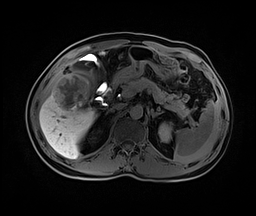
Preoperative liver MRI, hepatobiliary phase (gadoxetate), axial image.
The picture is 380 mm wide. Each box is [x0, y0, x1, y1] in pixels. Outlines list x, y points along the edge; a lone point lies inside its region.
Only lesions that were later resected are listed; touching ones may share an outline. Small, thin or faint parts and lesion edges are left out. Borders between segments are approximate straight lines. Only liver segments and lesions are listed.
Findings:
- Segment V (right anterior section, inferior): outline 75,71 86,72 93,78 94,91 90,99 90,104 92,109 96,110 97,114 94,116 39,116 39,109 49,98 51,91 54,86 54,83 63,74
- Segment VI (right posterior section, inferior): outline 75,116 95,116 95,117 89,125 83,136 76,142 76,149 79,152 78,156 76,158 69,158 61,155 49,144 47,141 47,138 41,130 39,117
- Focal liver lesion: outline 65,75 75,75 89,86 90,99 82,108 72,110 65,109 58,105 56,105 53,99 52,90 58,79; lying in segment V; measuring 59 mm on this slice